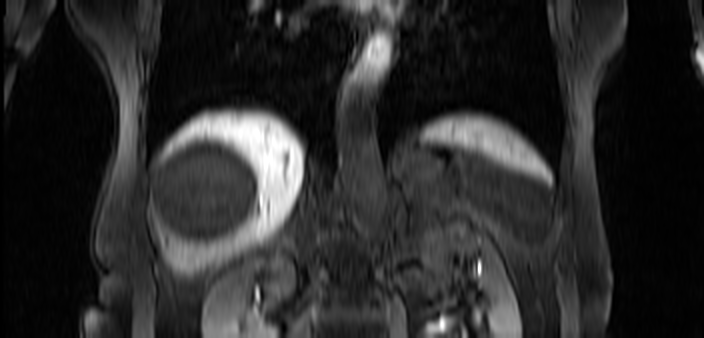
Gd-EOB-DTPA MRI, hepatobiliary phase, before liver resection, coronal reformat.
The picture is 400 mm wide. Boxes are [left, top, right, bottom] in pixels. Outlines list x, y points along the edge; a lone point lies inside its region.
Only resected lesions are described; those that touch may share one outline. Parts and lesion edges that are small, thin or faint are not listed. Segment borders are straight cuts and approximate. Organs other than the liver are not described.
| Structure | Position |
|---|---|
| segment II | outline 453,116 484,116 486,121 498,121 501,127 508,127 511,132 518,132 521,137 525,138 525,141 422,141 422,133 426,132 429,127 436,127 439,121 451,121 |
| segment III | outline 525,142 539,154 543,164 549,165 550,184 547,184 545,179 529,179 526,173 505,168 502,163 497,163 494,157 488,157 486,152 473,152 470,147 428,146 428,143 |
| segment VI | outline 149,179 301,180 301,183 285,220 260,242 239,247 237,252 229,252 218,263 189,268 183,274 181,269 178,273 166,262 162,252 |
| segment VII | outline 207,111 234,111 237,116 248,116 254,111 257,116 274,116 297,138 301,149 301,179 151,179 148,172 150,159 158,157 160,149 175,132 188,127 191,121 204,116 |
| hepatic lesion | outline 197,132 212,132 215,137 222,137 225,143 239,149 242,158 248,158 255,165 257,183 253,209 235,228 233,236 224,242 179,242 158,220 154,209 150,165 155,158 172,153; in segment VI, extending into segment VII; measuring 66 mm on this slice; darker than the surrounding parenchyma |